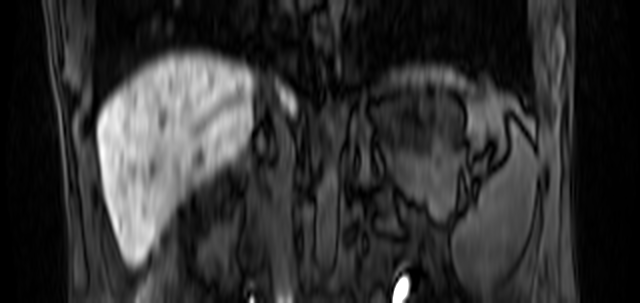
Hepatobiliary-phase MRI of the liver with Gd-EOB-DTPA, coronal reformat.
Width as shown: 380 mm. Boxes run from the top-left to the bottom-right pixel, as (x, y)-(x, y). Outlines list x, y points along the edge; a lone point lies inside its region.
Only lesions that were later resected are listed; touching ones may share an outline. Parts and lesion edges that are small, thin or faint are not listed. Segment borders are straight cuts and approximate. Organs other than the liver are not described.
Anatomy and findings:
- Segment VI: (98, 121)-(251, 267)
- Segment VII: (100, 51)-(253, 120)